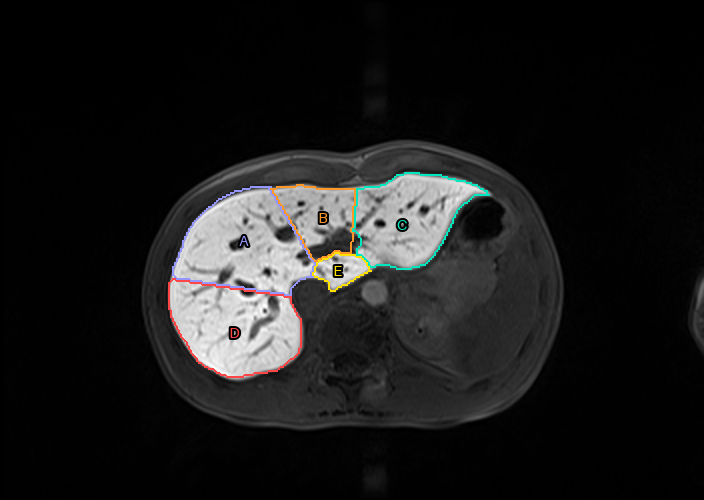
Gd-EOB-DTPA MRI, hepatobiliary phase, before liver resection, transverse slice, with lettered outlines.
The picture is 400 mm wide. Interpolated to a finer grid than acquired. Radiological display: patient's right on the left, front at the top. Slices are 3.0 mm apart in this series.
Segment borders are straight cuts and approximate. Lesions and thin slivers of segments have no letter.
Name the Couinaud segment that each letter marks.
A: segment VIII
B: segment IV
C: segment II
D: segment VII
E: segment I